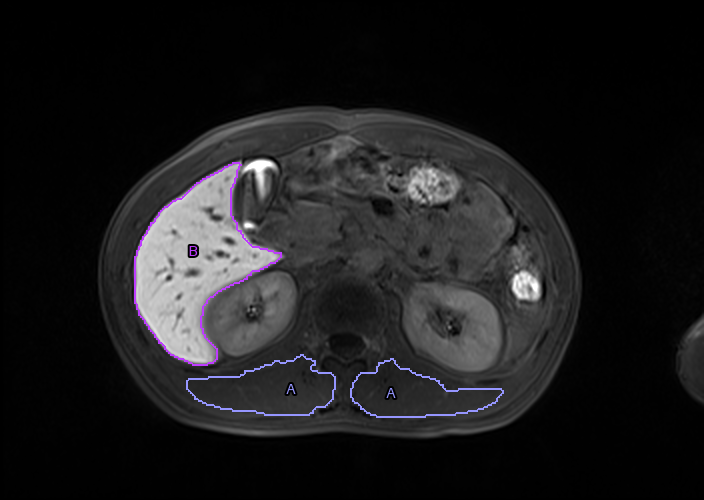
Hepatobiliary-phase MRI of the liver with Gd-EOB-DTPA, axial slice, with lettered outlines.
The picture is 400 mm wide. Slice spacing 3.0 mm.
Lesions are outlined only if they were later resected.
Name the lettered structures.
A: paraspinal muscle group
B: liver